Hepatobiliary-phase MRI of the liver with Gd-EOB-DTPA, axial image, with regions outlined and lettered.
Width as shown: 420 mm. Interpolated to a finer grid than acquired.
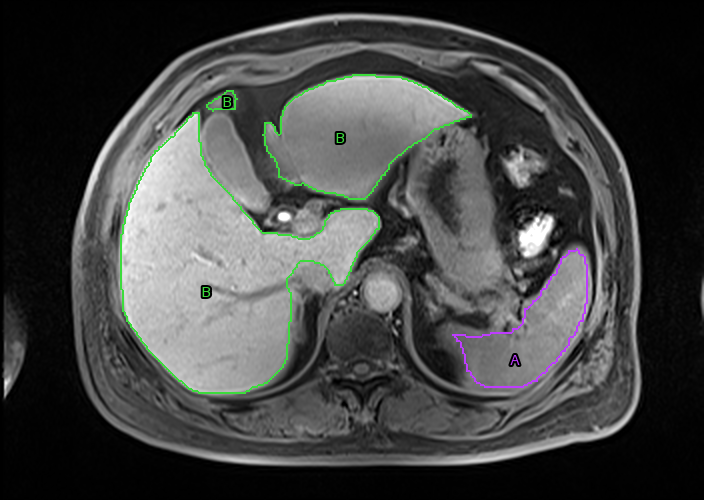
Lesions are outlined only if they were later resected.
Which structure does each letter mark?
A: spleen
B: liver